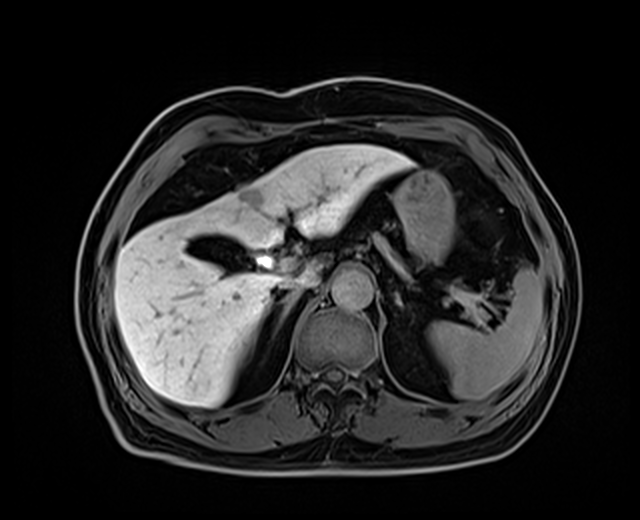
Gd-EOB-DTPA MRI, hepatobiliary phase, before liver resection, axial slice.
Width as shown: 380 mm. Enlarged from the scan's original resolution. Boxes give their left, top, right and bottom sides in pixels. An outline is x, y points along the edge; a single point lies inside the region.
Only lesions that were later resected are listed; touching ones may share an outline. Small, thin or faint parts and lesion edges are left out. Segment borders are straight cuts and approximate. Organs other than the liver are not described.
S3 lies at (321, 185). S4 is seen at (251, 215). S5 lies at (153, 269). S6 is seen at (188, 352).
No resected lesion lies on this slice.